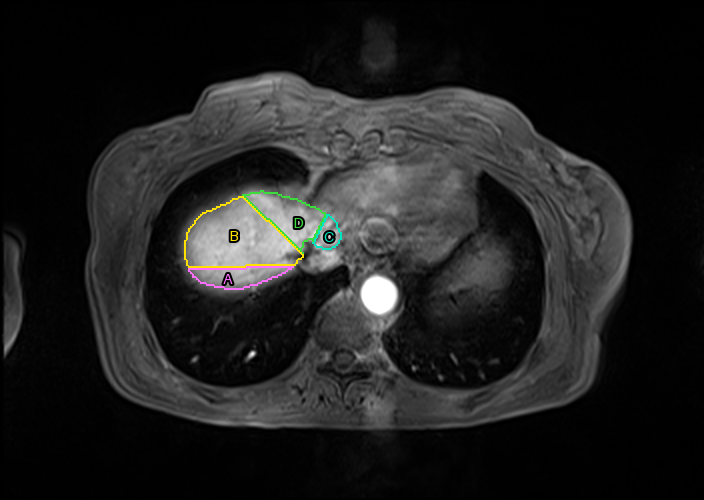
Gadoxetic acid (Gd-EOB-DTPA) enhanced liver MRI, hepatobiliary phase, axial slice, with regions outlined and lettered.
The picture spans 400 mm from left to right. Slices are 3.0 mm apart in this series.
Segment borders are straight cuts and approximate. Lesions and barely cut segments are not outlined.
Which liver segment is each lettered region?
A: segment VII
B: segment VIII
C: segment II
D: segment IV